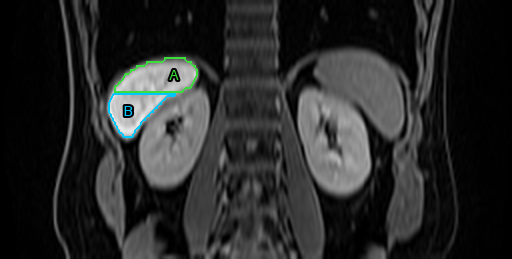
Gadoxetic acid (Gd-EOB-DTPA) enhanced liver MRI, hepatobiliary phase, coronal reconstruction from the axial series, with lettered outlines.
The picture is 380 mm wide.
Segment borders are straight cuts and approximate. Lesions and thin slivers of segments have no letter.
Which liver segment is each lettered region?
A: segment VII
B: segment VI